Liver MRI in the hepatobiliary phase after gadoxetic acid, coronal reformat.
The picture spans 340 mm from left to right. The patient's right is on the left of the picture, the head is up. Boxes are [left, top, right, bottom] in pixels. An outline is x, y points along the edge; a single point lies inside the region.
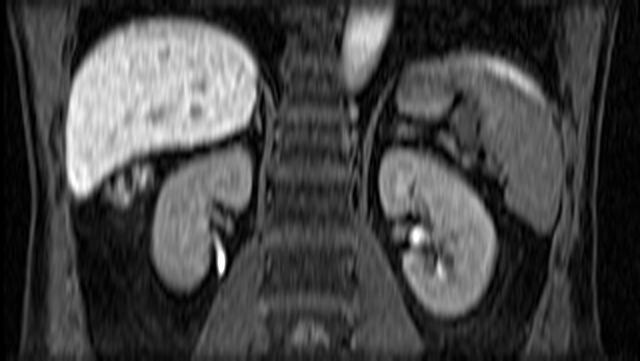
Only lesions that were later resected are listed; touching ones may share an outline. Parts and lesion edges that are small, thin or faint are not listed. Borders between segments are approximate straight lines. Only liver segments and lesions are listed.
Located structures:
- Segment VI: outline 68,113 249,113 249,117 238,129 219,134 216,140 195,140 192,146 149,146 146,151 133,151 130,157 97,179 84,196 77,196 70,184 66,162
- Segment VII: outline 153,17 180,17 183,23 208,23 211,28 220,28 223,34 236,39 251,57 255,69 251,111 68,112 74,80 86,57 117,28 124,28 127,23 150,23